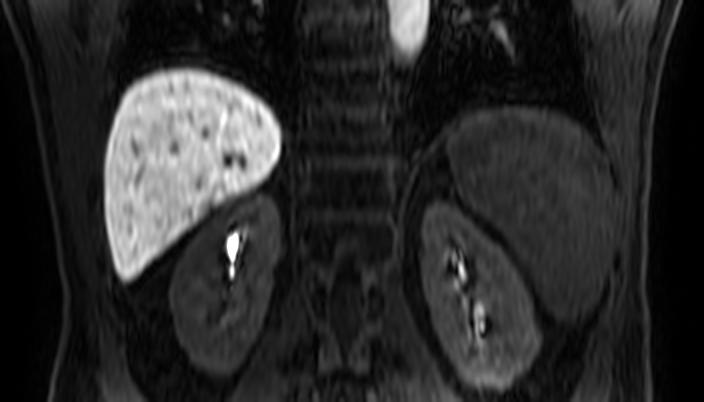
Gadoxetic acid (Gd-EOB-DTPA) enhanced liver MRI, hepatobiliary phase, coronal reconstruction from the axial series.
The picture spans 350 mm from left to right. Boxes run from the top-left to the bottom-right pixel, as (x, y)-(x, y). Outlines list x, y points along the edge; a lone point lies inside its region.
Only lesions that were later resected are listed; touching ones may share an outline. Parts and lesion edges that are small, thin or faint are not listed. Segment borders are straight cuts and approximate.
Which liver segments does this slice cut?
Segments VI and VII.
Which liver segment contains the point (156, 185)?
Segment VI (right posterior section, inferior).
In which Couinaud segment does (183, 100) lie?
Segment VII (right posterior section, superior).